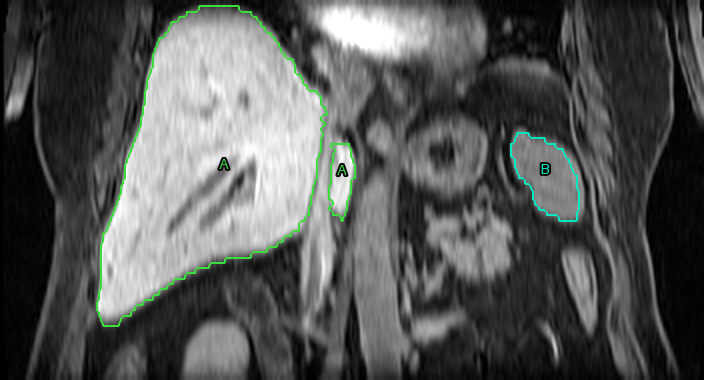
Preoperative liver MRI, hepatobiliary phase (gadoxetate), coronal reformatted image, with lettered outlines.
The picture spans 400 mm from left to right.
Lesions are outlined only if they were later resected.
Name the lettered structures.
A: liver
B: spleen